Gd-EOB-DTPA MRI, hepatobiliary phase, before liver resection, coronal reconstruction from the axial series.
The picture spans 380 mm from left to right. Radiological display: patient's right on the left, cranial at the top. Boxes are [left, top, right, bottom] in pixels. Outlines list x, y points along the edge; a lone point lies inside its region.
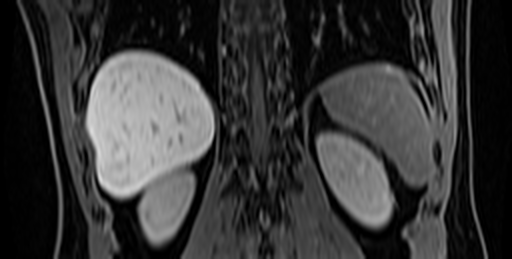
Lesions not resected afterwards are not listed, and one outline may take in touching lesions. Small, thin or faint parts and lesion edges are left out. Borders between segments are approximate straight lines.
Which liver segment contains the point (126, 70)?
Segment VII.
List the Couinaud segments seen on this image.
Segments VI and VII.
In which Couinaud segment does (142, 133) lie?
Segment VI.
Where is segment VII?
Outline 116,53 153,53 155,57 173,57 181,69 187,69 197,78 195,83 199,88 92,88 98,69 106,65 110,57 114,57.